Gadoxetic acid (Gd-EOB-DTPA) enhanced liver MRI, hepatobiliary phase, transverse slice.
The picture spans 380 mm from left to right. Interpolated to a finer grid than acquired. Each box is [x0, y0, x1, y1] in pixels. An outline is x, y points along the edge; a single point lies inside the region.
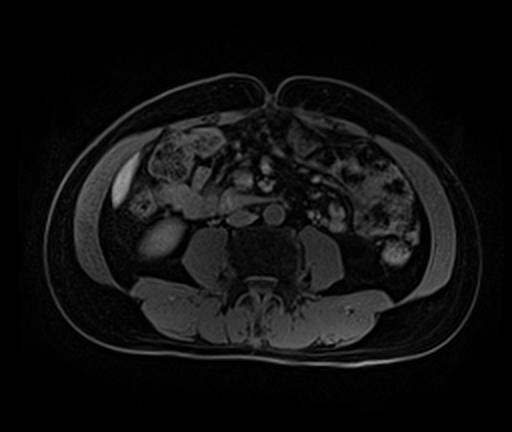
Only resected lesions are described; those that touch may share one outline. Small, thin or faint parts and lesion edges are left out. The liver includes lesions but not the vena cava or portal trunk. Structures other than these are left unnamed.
Liver: outline 130,160 135,160 135,165 133,166 133,171 131,172 127,189 119,201 114,201 114,184 116,183 116,178 122,171 122,168. The right paraspinal muscle group occupies outline 164,298 217,300 222,312 227,312 230,308 241,308 247,314 247,335 241,341 210,341 199,333 193,336 193,341 166,337 142,309 144,302. The left paraspinal muscle group lies at outline 304,302 313,302 342,312 369,314 373,318 373,327 363,339 343,347 336,347 333,343 326,345 325,341 312,341 305,347 272,347 262,329 268,314 274,310 291,312.
No lesion that was later resected is cut by this slice.